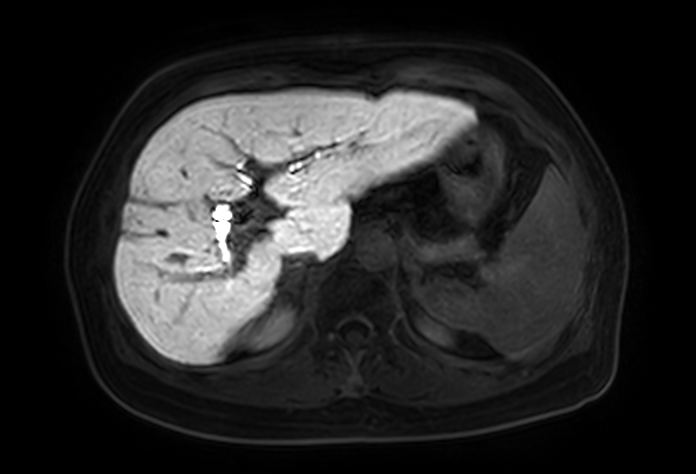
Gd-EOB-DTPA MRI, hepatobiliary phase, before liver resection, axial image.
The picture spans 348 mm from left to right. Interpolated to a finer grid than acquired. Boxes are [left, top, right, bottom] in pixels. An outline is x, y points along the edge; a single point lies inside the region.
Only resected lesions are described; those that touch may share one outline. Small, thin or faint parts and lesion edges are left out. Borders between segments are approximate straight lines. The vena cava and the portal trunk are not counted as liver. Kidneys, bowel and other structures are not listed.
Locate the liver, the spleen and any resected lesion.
Liver: outline 308,90 361,92 372,102 398,92 423,94 459,102 473,117 431,155 348,193 349,227 337,251 323,259 309,251 282,253 263,307 233,332 213,361 188,363 160,353 138,331 116,287 116,242 140,156 156,132 192,102. The spleen is seen at outline 546,174 563,178 575,208 575,283 557,323 548,325 535,341 523,347 494,347 479,331 458,329 445,315 432,313 420,292 428,284 470,290 485,284.
No resected lesion lies on this slice.